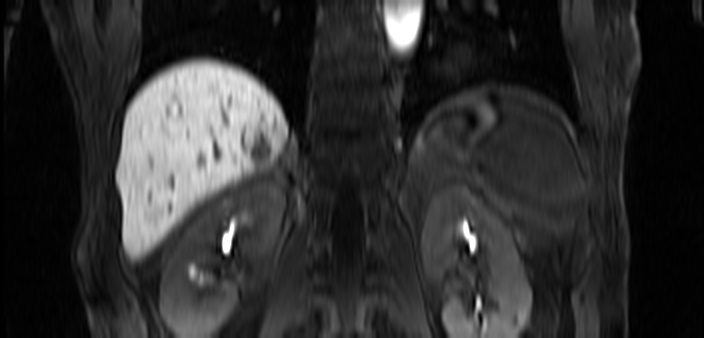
Gd-EOB-DTPA MRI, hepatobiliary phase, before liver resection, coronal reconstruction from the axial series.
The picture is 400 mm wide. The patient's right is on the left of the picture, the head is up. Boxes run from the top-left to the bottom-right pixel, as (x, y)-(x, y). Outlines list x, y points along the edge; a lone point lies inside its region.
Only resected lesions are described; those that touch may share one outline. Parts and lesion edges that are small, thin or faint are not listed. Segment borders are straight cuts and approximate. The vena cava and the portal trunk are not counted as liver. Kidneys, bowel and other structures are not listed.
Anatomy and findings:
- Liver: (116, 58)-(289, 258)
- Spleen: (486, 90)-(581, 226)
No lesion that was later resected is cut by this slice.